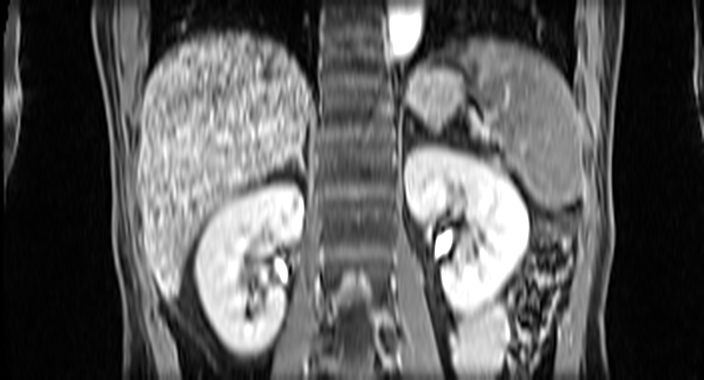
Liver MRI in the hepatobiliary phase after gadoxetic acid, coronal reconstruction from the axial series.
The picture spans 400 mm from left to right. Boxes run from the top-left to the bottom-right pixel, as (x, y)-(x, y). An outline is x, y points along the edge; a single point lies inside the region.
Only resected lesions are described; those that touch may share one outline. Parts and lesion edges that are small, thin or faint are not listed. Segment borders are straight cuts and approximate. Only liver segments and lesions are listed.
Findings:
- Segment V: outline (142, 132) (185, 132) (185, 141) (162, 142) (160, 152) (140, 152)
- Segment VI: outline (186, 132) (303, 132) (303, 141) (300, 152) (283, 152) (274, 168) (235, 178) (233, 193) (197, 217) (177, 294) (163, 295) (144, 246) (140, 153) (184, 143)
- Segment VII: outline (214, 32) (258, 37) (291, 54) (307, 91) (309, 114) (304, 131) (212, 131) (224, 125) (224, 117) (216, 114) (215, 105) (206, 104) (204, 89) (190, 88) (190, 80) (212, 77)
- Segment VIII: outline (207, 32) (213, 32) (211, 77) (191, 78) (189, 88) (205, 91) (205, 104) (215, 106) (215, 114) (223, 117) (223, 125) (213, 126) (211, 131) (142, 131) (146, 85) (162, 54) (172, 53) (183, 42) (196, 42)
No resected lesion lies on this slice.